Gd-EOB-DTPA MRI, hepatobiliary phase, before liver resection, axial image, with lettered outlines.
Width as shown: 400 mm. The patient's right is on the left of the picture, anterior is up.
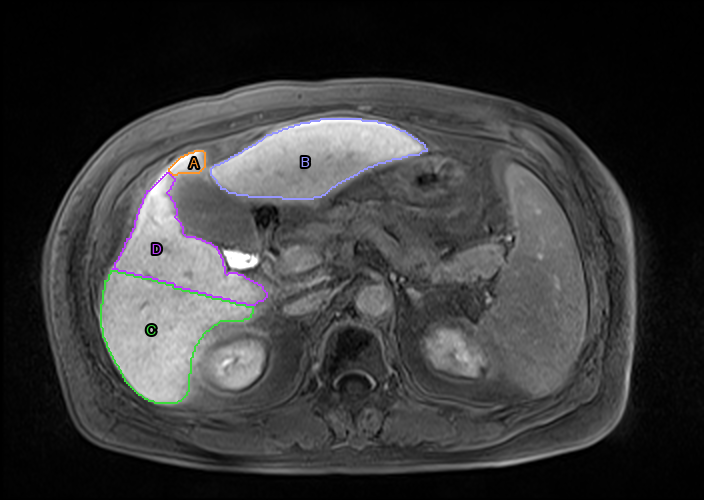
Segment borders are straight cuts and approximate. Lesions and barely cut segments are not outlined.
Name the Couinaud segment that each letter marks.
A: S4
B: S3
C: S6
D: S5